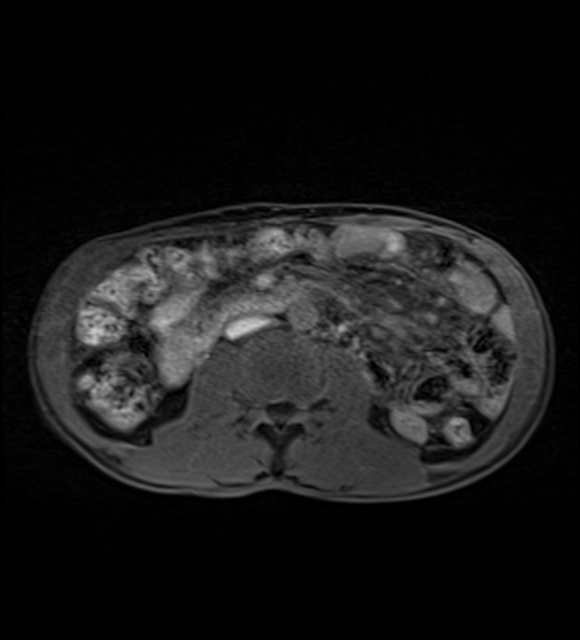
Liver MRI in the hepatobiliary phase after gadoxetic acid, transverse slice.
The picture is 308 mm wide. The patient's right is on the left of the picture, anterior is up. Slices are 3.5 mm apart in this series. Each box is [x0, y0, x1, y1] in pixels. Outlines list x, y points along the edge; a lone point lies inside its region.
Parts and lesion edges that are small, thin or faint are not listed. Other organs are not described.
The right paraspinal muscle group (erector spinae) is seen at [126, 428, 273, 481]. The left paraspinal muscle group (erector spinae) is seen at (340, 460).